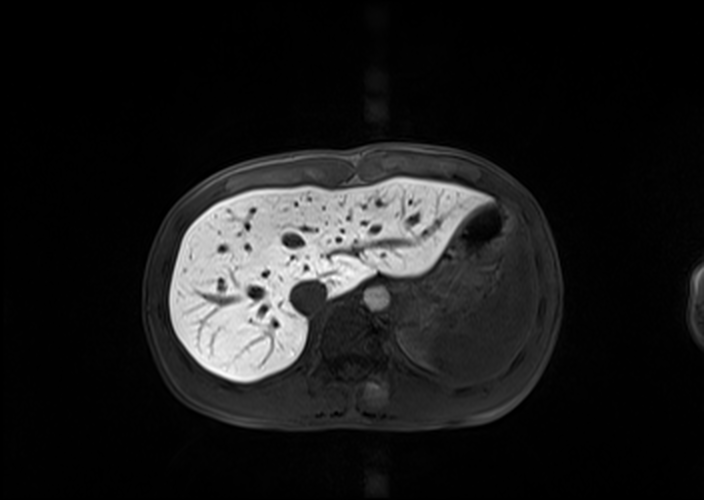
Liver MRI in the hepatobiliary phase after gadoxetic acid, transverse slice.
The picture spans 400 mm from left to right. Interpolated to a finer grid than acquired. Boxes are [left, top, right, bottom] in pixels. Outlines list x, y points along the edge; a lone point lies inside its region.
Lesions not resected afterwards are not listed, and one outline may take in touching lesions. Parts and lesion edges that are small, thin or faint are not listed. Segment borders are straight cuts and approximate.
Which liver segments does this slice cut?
Couinaud segments I, II, IV, VII and VIII.
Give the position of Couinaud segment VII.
Outline 172,280 289,296 305,318 305,335 299,351 285,367 257,383 232,383 210,375 176,339 170,319.
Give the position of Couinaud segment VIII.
Outline 254,188 275,188 317,270 315,279 298,283 291,297 174,279 172,266 184,230 216,200.
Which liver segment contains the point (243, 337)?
Couinaud segment VII.
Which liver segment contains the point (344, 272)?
Couinaud segment I.